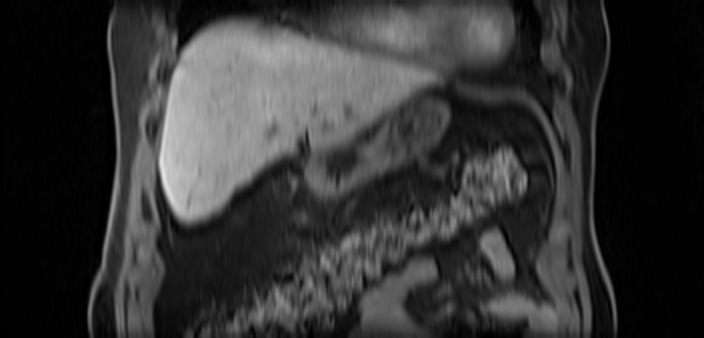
Preoperative liver MRI, hepatobiliary phase (gadoxetate), coronal reformat.
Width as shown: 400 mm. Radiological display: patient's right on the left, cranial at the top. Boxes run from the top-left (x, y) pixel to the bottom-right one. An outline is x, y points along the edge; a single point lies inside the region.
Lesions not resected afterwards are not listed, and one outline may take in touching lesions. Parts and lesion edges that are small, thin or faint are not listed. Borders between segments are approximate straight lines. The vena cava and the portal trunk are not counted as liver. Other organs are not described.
Liver: outline 233,16 256,21 263,32 292,32 351,58 402,63 437,77 426,89 413,89 350,142 313,152 306,132 296,147 267,163 264,173 233,189 222,210 175,216 158,151 174,70 182,48 201,26. The focal liver lesion lies at outline 345,100 347,101 347,104 349,106 353,107 355,112 353,120 344,120 342,112 344,109 344,101, located in segment 2, extending into segment 3, measuring 12 mm on this slice, hypointense to the surrounding liver.